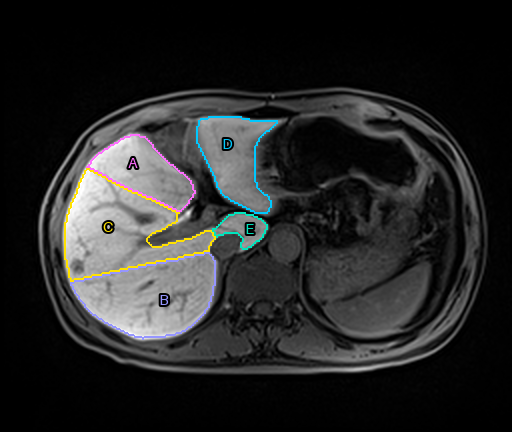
Preoperative liver MRI, hepatobiliary phase (gadoxetate), axial slice, with lettered outlines.
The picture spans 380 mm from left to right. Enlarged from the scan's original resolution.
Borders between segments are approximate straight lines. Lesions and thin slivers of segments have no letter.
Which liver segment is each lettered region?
A: segment IV (left medial section)
B: segment VI (right posterior section, inferior)
C: segment V (right anterior section, inferior)
D: segment III (left lateral section, inferior)
E: segment I (caudate lobe)